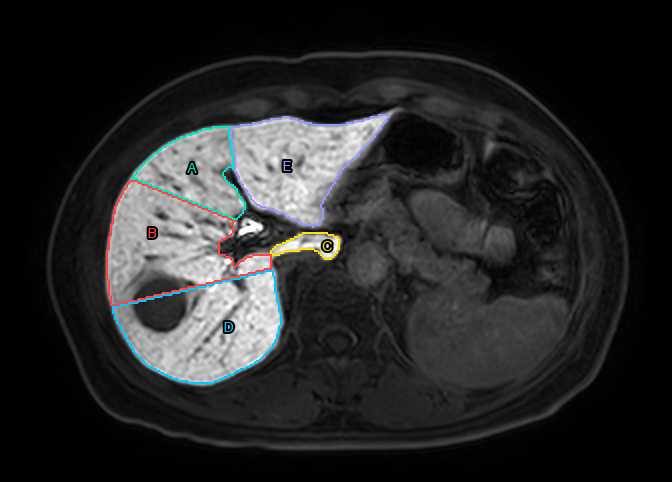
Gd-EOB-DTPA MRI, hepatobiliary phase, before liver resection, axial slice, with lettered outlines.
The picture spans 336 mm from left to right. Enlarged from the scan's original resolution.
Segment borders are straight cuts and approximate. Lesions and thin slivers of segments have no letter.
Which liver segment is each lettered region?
A: S4
B: S5
C: S1
D: S6
E: S3